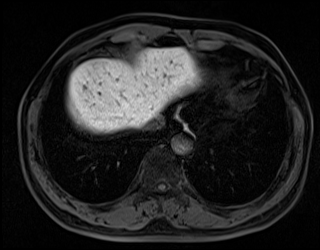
Hepatobiliary-phase MRI of the liver with Gd-EOB-DTPA, axial image.
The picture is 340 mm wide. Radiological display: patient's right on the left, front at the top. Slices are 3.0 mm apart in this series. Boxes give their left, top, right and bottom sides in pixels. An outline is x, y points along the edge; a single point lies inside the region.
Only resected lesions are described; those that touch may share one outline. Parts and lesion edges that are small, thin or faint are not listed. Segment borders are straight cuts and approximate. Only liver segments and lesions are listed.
Couinaud segment II is seen at left=159, top=48, right=197, bottom=105. Couinaud segment IV: outline (147, 49) (158, 49) (160, 107) (151, 117) (143, 121) (84, 69) (81, 64) (94, 59) (118, 59) (121, 61) (123, 60) (134, 68) (139, 56). Couinaud segment VIII is seen at outline (80, 65) (142, 121) (138, 127) (125, 127) (111, 133) (97, 133) (80, 127) (72, 120) (65, 103) (65, 88) (68, 75).
No lesion that was later resected is cut by this slice.